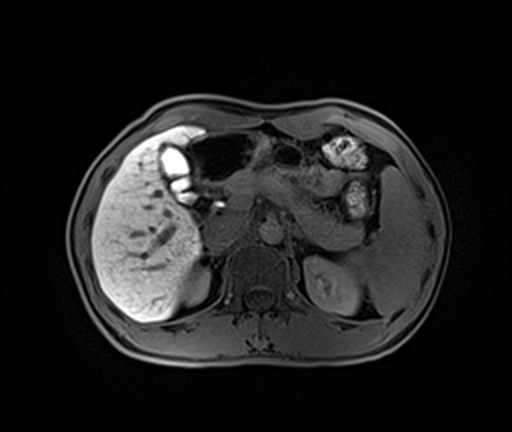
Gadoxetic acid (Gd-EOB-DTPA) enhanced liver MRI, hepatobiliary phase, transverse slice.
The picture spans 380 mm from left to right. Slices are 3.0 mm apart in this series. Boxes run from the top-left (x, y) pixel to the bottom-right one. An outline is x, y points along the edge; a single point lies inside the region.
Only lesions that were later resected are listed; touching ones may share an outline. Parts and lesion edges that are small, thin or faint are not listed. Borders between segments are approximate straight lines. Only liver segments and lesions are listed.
Segment 4: (181, 135). Segment 5 lies at (136, 200). Segment 6 lies at (141, 272).
No lesion that was later resected is cut by this slice.